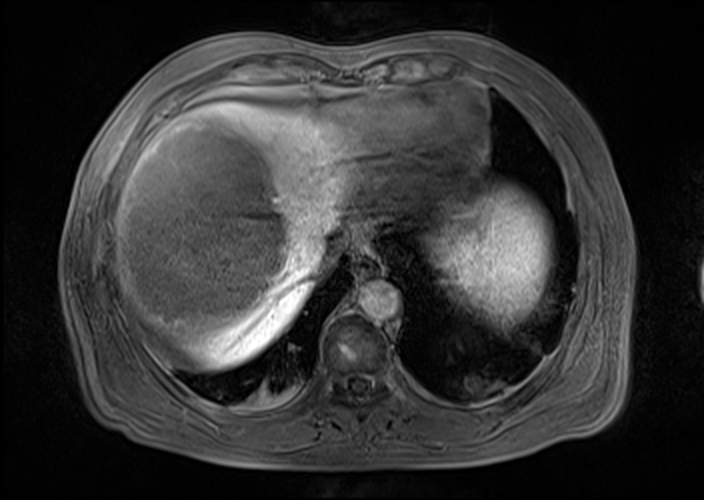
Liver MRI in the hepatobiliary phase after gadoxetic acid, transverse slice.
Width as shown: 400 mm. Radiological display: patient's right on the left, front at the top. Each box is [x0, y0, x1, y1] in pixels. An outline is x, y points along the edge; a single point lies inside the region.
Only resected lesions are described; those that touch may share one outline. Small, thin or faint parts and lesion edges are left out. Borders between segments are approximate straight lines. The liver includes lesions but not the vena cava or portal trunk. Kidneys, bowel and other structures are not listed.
Anatomy and findings:
- Liver: outline 216,100 263,106 278,116 297,116 323,128 337,142 333,152 333,177 337,189 331,206 331,227 321,240 319,265 305,284 307,291 291,319 245,359 225,369 198,371 176,357 120,303 120,282 114,269 114,212 122,188 148,144 180,114 and outline 502,194 515,196 541,218 547,234 547,273 537,301 523,315 496,321 480,315 466,296 444,279 438,250 444,234 456,222
- Lesion: outline 204,118 237,126 263,150 271,166 277,205 289,220 289,255 279,275 249,311 230,319 221,331 186,333 166,325 146,307 122,257 122,234 134,203 140,166 150,146 176,124; located in segment VIII; longest diameter 124 mm here; hypointense to the surrounding liver